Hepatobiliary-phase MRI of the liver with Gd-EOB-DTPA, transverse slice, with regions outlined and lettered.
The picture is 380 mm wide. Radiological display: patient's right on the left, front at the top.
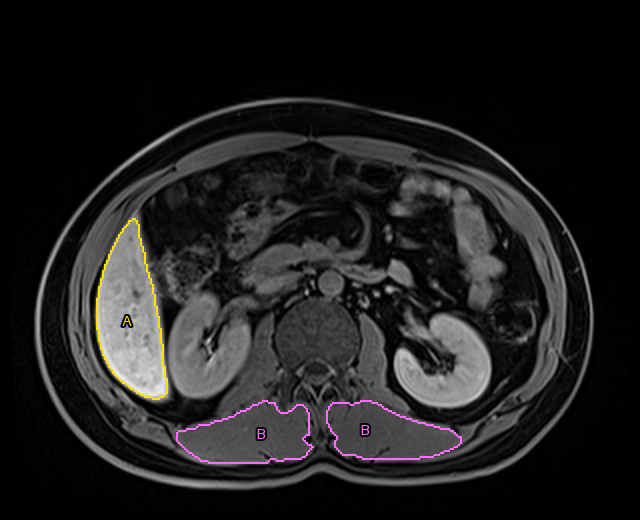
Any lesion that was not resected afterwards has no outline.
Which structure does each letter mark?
A: liver
B: paraspinal muscle group